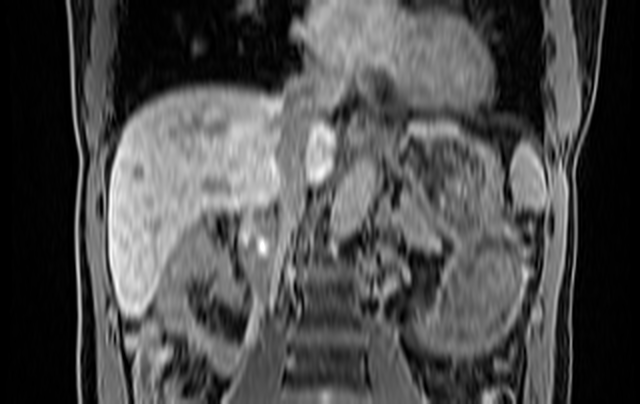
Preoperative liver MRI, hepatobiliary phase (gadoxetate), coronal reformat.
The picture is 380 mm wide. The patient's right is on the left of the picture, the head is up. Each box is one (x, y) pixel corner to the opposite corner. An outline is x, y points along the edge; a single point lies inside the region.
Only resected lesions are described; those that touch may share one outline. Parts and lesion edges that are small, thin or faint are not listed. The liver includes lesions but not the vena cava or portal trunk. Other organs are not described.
The liver is seen at outline 187,86 236,86 239,91 274,101 279,107 275,160 283,175 275,188 277,195 259,201 254,211 207,211 187,226 177,246 167,253 163,271 157,274 149,306 140,317 125,317 116,301 108,256 108,183 114,152 131,116 and outline 313,121 331,122 337,155 333,162 333,170 325,180 318,186 307,186 304,180 304,152 and point (417, 128). Spleen: outline 517,146 530,146 535,152 541,167 544,206 525,206 516,200 516,193 512,190 512,157 516,155.
No resected lesion lies on this slice.